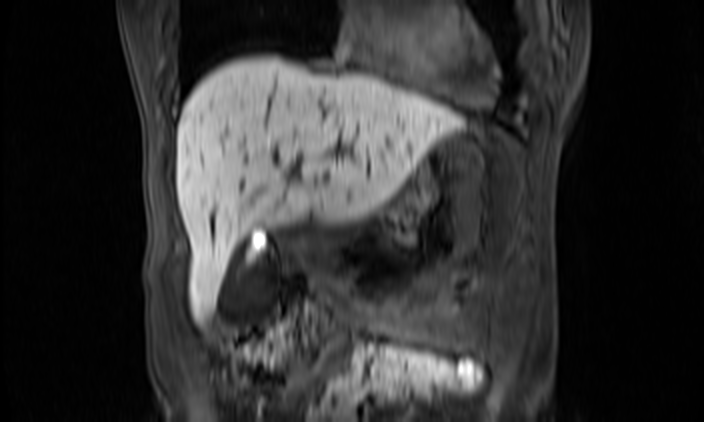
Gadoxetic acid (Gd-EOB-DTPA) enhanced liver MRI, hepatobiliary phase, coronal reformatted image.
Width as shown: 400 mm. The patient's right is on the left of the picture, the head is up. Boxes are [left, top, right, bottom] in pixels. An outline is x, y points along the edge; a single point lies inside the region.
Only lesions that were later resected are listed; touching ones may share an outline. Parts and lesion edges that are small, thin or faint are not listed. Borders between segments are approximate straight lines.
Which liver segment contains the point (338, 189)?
S3.
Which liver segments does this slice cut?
S2, S3, S4, S5 and S8.